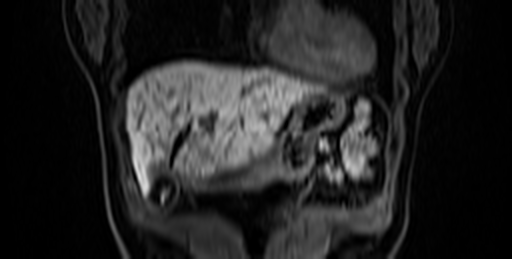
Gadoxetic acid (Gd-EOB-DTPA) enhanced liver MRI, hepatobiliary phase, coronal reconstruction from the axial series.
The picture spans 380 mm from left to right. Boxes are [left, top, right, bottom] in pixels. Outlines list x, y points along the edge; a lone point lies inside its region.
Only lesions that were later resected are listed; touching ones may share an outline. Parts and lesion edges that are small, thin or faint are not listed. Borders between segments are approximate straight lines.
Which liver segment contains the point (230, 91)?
Segment II.
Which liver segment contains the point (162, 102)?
Segment IV.
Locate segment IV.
Outline 172,62 205,62 211,66 209,81 201,109 171,140 169,155 155,163 147,157 145,171 153,183 141,188 126,126 126,99 130,87 143,74.
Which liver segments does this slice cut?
Segments II, III and IV.